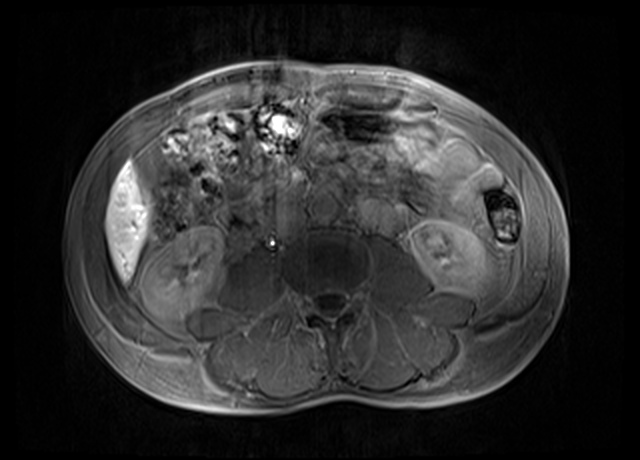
Gadoxetic acid (Gd-EOB-DTPA) enhanced liver MRI, hepatobiliary phase, axial slice.
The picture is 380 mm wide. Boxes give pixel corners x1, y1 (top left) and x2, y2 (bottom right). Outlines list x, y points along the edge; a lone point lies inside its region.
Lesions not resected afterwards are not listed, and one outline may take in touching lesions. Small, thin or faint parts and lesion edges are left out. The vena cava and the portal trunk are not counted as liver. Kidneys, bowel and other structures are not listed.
The liver lies at outline 126,164 133,172 145,208 145,233 133,271 124,279 110,251 106,216 114,184. The right back muscle group (paraspinal) is seen at outline 276,320 285,322 280,338 309,336 319,354 315,375 303,387 268,397 253,389 220,391 202,381 198,373 200,356 243,342 246,334 259,334 262,342 271,342 270,328. The left back muscle group (paraspinal) is seen at outline 368,324 421,326 424,330 443,334 451,344 449,357 437,369 429,373 418,371 403,385 393,389 354,385 344,375 342,338 350,328 361,330.
No lesion that was later resected is cut by this slice.